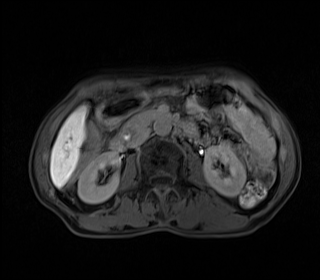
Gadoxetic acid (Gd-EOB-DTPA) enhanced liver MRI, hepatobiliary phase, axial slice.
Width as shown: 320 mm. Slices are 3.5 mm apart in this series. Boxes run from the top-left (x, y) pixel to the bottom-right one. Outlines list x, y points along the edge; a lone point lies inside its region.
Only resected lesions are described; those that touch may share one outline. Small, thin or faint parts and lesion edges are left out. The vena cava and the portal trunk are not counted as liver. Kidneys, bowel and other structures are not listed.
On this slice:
- Liver: outline 85,102 89,105 89,109 84,119 84,135 78,147 79,158 66,182 58,187 54,183 50,171 52,151 67,118 75,108
- Right paraspinal musculature: outline 124,197 128,197 132,200 136,199 139,204 145,198 148,199 155,208 154,218 149,219 147,224 143,227 125,224 121,228 92,228 82,223 83,216 110,215 115,213
- Left paraspinal musculature: outline 200,195 212,205 221,208 230,214 244,216 246,221 235,227 206,229 202,222 189,227 182,227 178,225 175,220 170,219 170,204 172,202 177,198 187,200
This slice passes through no resected lesion.